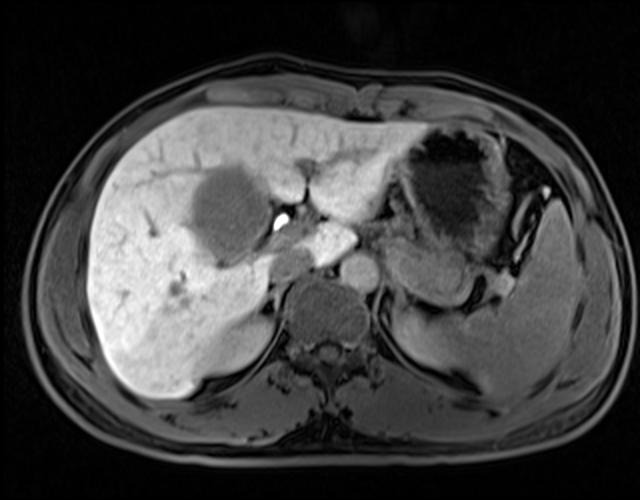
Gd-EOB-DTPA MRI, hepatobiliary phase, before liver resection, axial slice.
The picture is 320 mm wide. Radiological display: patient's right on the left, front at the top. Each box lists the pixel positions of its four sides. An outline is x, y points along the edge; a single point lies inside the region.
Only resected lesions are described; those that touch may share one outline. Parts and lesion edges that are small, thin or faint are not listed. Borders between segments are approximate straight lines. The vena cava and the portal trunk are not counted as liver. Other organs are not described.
The liver lies at outline (216, 106) (417, 122) (425, 131) (387, 162) (367, 209) (347, 224) (353, 245) (323, 265) (304, 247) (330, 219) (310, 195) (322, 170) (302, 159) (301, 199) (269, 192) (271, 219) (253, 248) (269, 258) (259, 303) (219, 332) (189, 393) (148, 397) (116, 375) (102, 349) (88, 303) (90, 230) (100, 194) (130, 148) (186, 112). The spleen is seen at outline (554, 200) (561, 202) (565, 212) (577, 260) (577, 299) (567, 326) (567, 343) (549, 371) (529, 387) (511, 395) (488, 393) (458, 349) (460, 326) (476, 312) (493, 312) (502, 302) (512, 299) (532, 259) (542, 216). The hepatic lesion occupies left=186, top=164, right=271, bottom=261, located in segment 5, 51 mm across on this slice, hypointense relative to the liver.